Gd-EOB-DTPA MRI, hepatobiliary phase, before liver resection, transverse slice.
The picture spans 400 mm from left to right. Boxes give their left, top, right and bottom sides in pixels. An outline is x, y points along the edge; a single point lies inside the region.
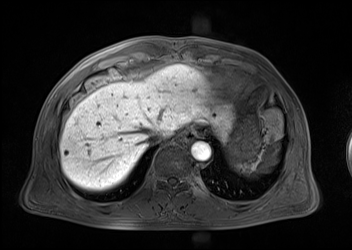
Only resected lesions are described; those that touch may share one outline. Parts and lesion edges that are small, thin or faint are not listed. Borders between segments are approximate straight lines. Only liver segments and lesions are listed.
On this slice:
- Segment II: (183, 95)
- Segment IV: (135, 102)
- Segment VII: (101, 172)
- Segment VIII: (91, 130)
No resected lesion lies on this slice.